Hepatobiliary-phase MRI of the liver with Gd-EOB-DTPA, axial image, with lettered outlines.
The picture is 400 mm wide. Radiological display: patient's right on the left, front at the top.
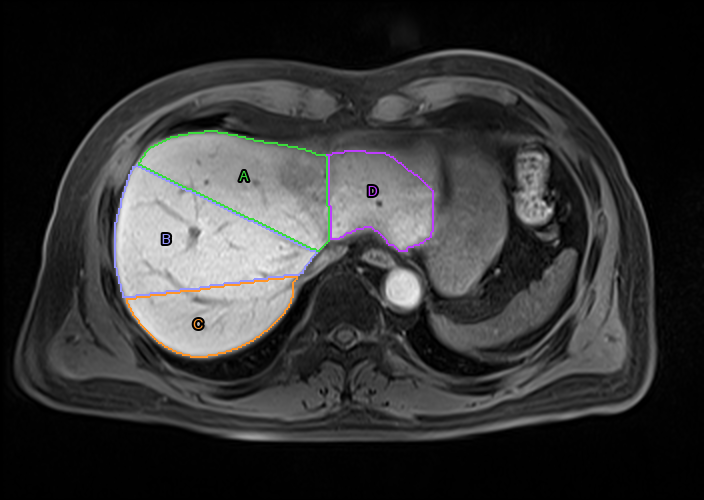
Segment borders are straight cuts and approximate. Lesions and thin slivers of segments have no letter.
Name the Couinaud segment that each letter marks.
A: Couinaud segment IV
B: Couinaud segment VIII
C: Couinaud segment VII
D: Couinaud segment II